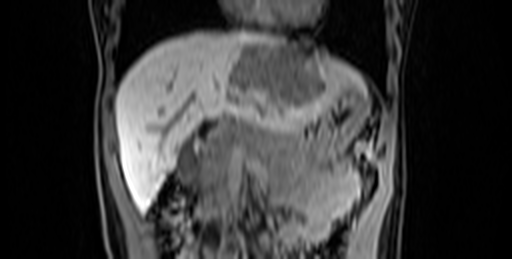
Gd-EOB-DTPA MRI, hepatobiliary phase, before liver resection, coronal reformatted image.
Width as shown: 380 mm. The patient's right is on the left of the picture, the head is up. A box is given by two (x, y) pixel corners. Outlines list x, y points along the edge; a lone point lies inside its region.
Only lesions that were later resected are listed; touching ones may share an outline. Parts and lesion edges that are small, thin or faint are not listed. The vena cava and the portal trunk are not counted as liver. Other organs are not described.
The liver is seen at outline (183, 32) (266, 32) (278, 36) (285, 45) (319, 45) (351, 65) (363, 87) (343, 88) (313, 120) (297, 124) (288, 133) (256, 124) (246, 112) (230, 109) (219, 116) (205, 116) (181, 142) (175, 164) (155, 197) (140, 209) (130, 193) (120, 156) (116, 98) (128, 69) (148, 49). Focal liver lesion: (230, 45)-(325, 116), longest diameter 72 mm here, darker than the surrounding parenchyma.